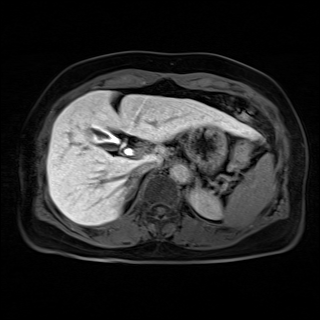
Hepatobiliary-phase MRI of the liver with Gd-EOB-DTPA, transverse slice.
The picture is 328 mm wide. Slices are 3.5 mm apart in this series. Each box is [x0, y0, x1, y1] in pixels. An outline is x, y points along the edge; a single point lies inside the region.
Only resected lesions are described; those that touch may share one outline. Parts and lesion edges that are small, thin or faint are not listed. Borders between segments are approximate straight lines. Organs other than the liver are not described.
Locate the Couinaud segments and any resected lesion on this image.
S1 is seen at outline 157,144 162,144 166,149 165,154 163,156 163,159 159,164 157,164 155,161 144,162 143,163 137,162 138,160 141,159 146,154 150,153. S3 lies at [118, 93, 266, 142]. S4: outline 94,91 120,92 110,103 118,114 118,125 122,130 105,125 89,126 62,112 65,107. S5: outline 60,113 90,127 84,131 84,137 89,142 111,156 136,159 137,163 129,168 60,177 47,177 47,159 51,132 53,124. S6: [47, 168, 132, 226].
No lesion that was later resected is cut by this slice.